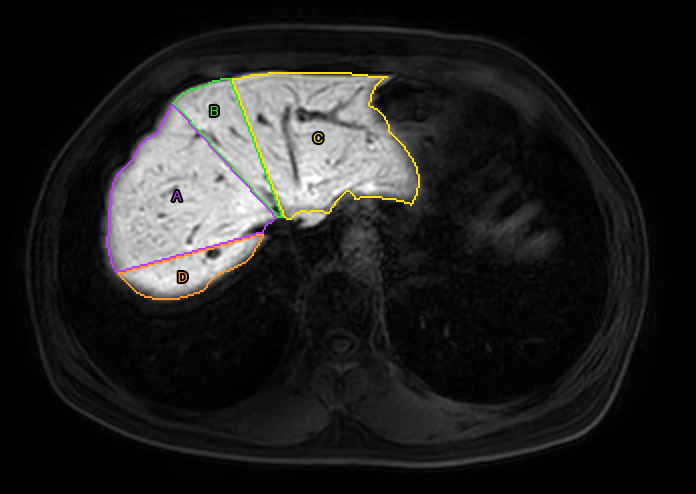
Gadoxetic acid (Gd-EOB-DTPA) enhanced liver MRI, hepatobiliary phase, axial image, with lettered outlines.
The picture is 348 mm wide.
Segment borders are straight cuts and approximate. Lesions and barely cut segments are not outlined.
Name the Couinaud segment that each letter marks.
A: S8
B: S4
C: S2
D: S7